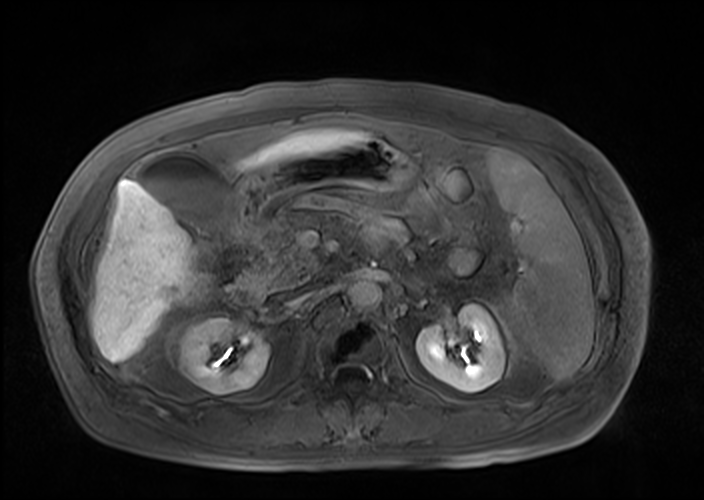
Gd-EOB-DTPA MRI, hepatobiliary phase, before liver resection, transverse slice.
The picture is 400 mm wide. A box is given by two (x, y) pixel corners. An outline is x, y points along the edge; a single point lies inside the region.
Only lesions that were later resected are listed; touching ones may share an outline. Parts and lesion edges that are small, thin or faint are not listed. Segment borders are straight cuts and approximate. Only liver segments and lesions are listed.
Segment III lies at outline (314, 130) (363, 130) (369, 134) (369, 143) (348, 143) (325, 153) (272, 159) (249, 169) (238, 167) (244, 158) (277, 144) (286, 136). Segment V lies at outline (122, 180) (133, 180) (161, 202) (171, 212) (175, 225) (191, 238) (187, 277) (179, 285) (168, 285) (104, 253) (112, 233) (118, 207) (118, 186). Segment VI: outline (102, 254) (109, 254) (129, 264) (130, 268) (171, 286) (173, 292) (171, 305) (161, 316) (159, 329) (145, 340) (137, 353) (123, 361) (104, 359) (94, 335) (96, 274).
No lesion that was later resected is cut by this slice.